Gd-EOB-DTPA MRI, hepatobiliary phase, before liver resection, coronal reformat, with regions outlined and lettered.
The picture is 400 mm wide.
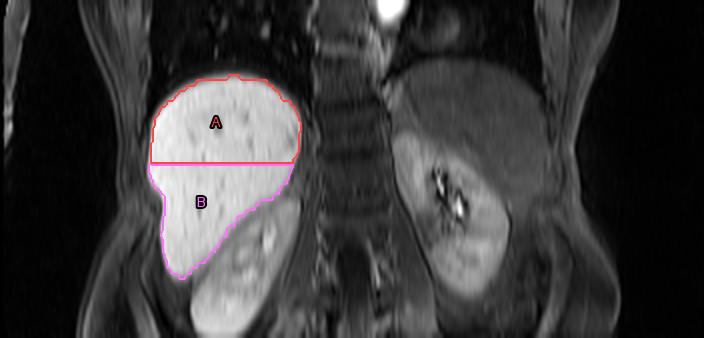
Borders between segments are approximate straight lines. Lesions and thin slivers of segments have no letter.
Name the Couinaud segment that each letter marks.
A: Couinaud segment VII
B: Couinaud segment VI